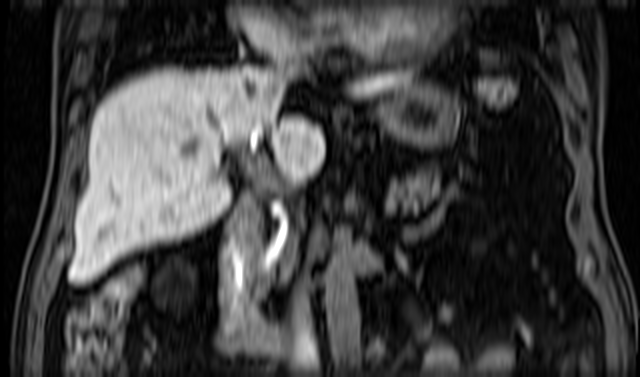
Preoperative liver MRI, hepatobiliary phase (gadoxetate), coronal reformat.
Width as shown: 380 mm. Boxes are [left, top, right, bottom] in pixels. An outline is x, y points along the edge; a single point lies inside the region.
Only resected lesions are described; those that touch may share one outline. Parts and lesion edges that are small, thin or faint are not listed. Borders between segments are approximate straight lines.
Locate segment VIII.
Outline 147,71 229,71 223,78 227,86 219,89 217,98 210,105 195,105 187,113 201,136 203,152 88,152 90,125 102,101 123,82 144,77.
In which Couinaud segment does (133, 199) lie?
Segment V.
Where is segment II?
Outline 369,71 416,71 417,80 407,81 404,87 395,87 392,93 377,93 374,99 345,99 340,89 346,88 355,77 366,77.
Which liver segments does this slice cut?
Segments I, II, IV, V and VIII.
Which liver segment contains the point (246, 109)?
Segment IV.
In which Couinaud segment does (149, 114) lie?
Segment VIII.